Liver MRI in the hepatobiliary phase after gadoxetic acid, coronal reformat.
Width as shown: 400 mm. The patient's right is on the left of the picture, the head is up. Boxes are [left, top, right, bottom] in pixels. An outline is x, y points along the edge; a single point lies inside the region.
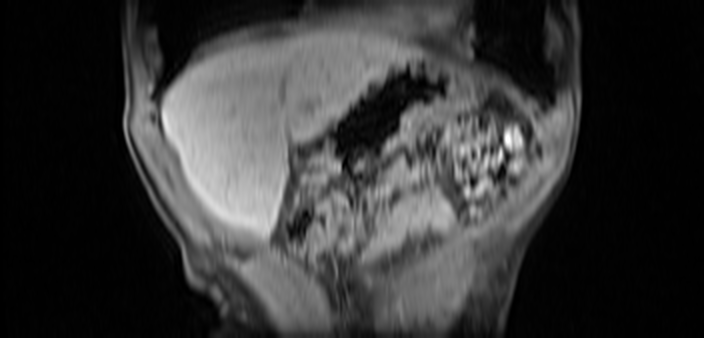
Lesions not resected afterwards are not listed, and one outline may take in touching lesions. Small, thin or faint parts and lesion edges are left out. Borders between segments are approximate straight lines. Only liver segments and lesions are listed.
Located structures:
- Segment 2: outline 308,32 388,32 401,42 416,42 417,51 423,56 401,57 398,62 389,62 389,72 382,78 371,78 367,88 346,110 300,110 298,96 314,83 316,77 308,72
- Segment 3: outline 299,111 343,111 343,114 337,120 331,120 324,131 311,136 308,142 293,142 292,122
- Segment 4: outline 301,32 307,32 307,72 315,77 297,96 275,225 268,237 249,237 238,202 186,162 182,117 198,116 225,74 254,61 259,42
- Segment 5: outline 170,143 183,143 185,162 193,165 199,180 209,180 237,202 241,231 229,231 238,225 236,221 225,221 206,209 204,196 188,183 188,170
- Segment 8: outline 239,42 256,42 257,56 225,73 215,98 201,105 198,115 181,117 183,142 169,142 162,125 168,91 190,72 193,63 212,58 218,48 236,48
This slice passes through no resected lesion.